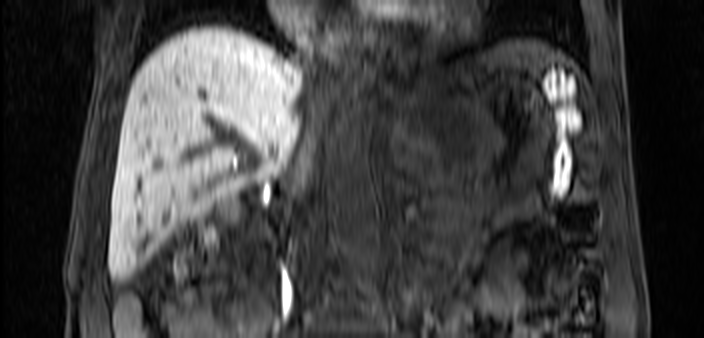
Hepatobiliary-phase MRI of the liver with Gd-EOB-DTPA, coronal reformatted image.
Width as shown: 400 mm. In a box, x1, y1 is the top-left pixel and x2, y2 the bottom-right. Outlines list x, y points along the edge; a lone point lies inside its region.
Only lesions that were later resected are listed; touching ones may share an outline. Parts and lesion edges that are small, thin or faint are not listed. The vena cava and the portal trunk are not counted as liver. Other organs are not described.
The liver lies at box x1=108 y1=21 x2=303 y2=284 and point (438, 142).